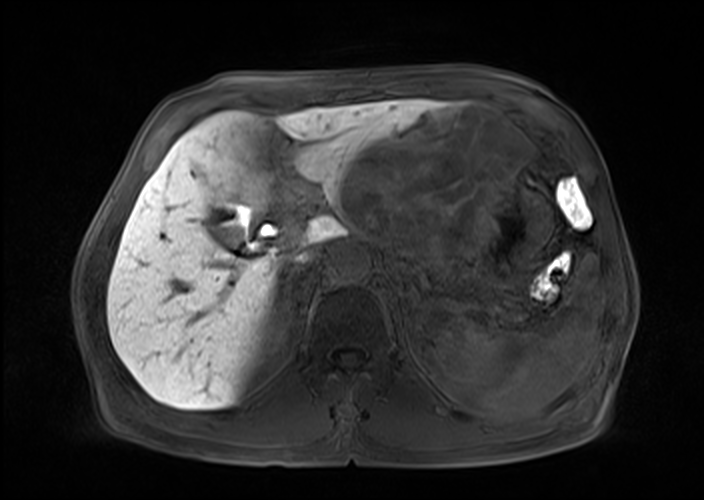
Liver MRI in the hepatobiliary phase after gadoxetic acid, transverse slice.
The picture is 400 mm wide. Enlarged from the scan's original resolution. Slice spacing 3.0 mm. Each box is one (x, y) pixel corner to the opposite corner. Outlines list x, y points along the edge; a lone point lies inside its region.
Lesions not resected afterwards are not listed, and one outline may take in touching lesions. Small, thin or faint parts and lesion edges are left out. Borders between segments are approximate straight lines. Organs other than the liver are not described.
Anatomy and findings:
- Segment I: outline 312,216 331,216 335,218 345,228 345,233 326,239 325,243 321,245 306,245 304,230
- Segment III: outline 394,98 477,100 501,112 535,146 535,155 499,194 467,251 453,263 426,263 396,255 348,231 334,215 320,186 306,179 290,159 296,140 272,123 278,112
- Segment IV: outline 224,110 255,112 261,118 251,136 251,151 263,174 263,197 253,211 230,207 160,167 170,146 186,130 206,116
- Segment V: outline 158,166 225,204 214,205 207,212 205,225 230,254 263,254 269,262 269,277 265,281 106,305 110,268 122,228 140,190
- Segment VI: outline 266,280 269,282 269,301 251,334 235,403 231,407 196,411 162,403 138,383 114,349 106,319 106,306 110,304
- Hepatic lesion: outline 468,100 477,100 501,112 535,146 535,155 491,186 473,218 471,243 457,261 426,263 407,255 396,255 342,223 338,178 360,144 399,128 416,108; located in segment III; longest diameter 117 mm here; hypointense relative to the liver